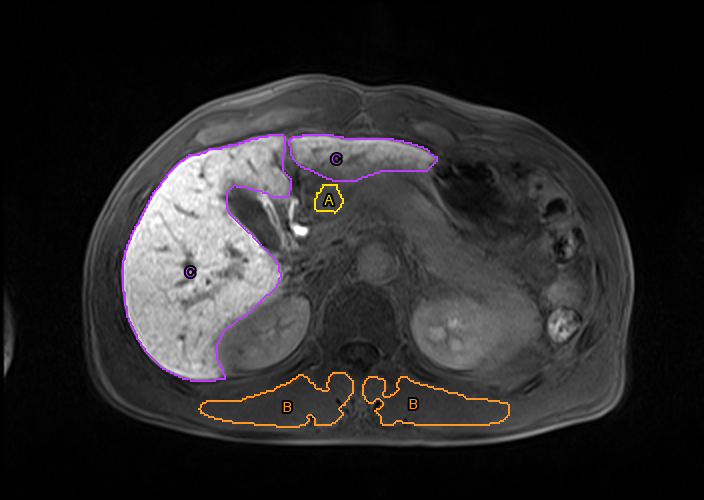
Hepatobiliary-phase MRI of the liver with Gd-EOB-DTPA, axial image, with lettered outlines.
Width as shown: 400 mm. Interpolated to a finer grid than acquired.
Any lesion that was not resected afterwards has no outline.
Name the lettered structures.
A: hepatic lesion (later resected)
B: paraspinal muscle group (erector spinae)
C: liver